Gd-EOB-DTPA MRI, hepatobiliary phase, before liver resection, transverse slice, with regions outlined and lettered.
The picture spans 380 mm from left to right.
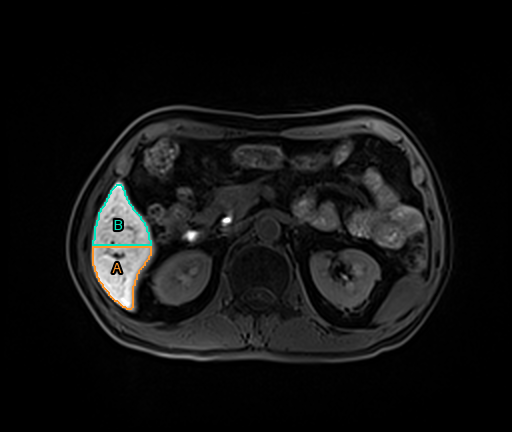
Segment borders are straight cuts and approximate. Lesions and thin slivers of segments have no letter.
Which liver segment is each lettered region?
A: segment VI (right posterior section, inferior)
B: segment V (right anterior section, inferior)